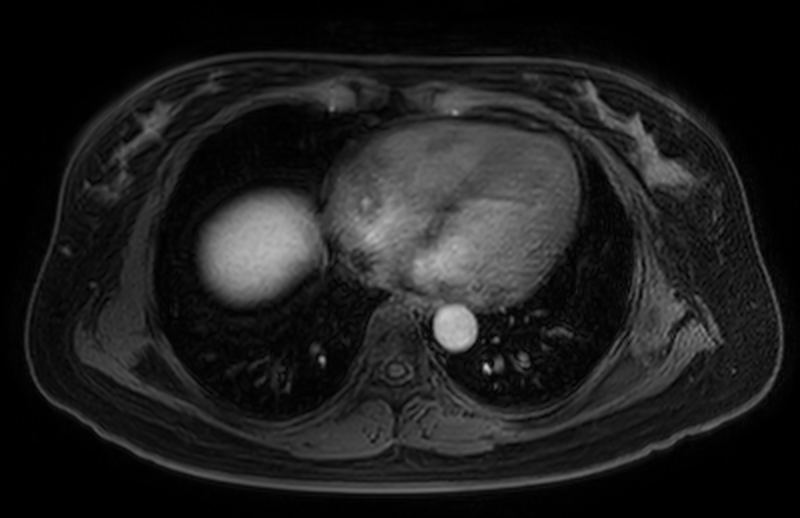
Gd-EOB-DTPA MRI, hepatobiliary phase, before liver resection, transverse slice.
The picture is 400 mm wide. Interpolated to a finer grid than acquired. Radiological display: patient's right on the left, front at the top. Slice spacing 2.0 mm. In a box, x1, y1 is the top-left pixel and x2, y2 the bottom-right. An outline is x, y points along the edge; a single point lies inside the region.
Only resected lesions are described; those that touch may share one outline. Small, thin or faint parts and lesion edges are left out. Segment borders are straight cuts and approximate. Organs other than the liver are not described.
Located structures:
- Segment 4: (286, 215)
- Segment 8: (245, 258)
No resected lesion lies on this slice.